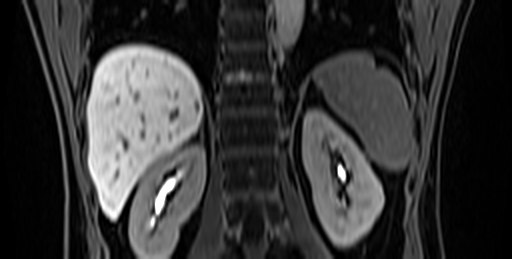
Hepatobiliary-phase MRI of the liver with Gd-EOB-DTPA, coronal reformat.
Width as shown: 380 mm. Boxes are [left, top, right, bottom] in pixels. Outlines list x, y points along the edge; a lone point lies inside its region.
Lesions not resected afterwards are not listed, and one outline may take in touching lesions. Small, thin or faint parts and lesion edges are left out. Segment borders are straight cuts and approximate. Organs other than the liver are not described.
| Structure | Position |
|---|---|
| segment 6 | outline 88,105 203,106 193,136 149,163 133,183 116,218 109,218 104,213 88,164 |
| segment 7 | outline 124,45 147,45 149,49 161,49 163,53 169,53 171,57 183,61 191,69 199,86 199,104 88,104 94,74 102,57 112,49 122,49 |
This slice passes through no resected lesion.